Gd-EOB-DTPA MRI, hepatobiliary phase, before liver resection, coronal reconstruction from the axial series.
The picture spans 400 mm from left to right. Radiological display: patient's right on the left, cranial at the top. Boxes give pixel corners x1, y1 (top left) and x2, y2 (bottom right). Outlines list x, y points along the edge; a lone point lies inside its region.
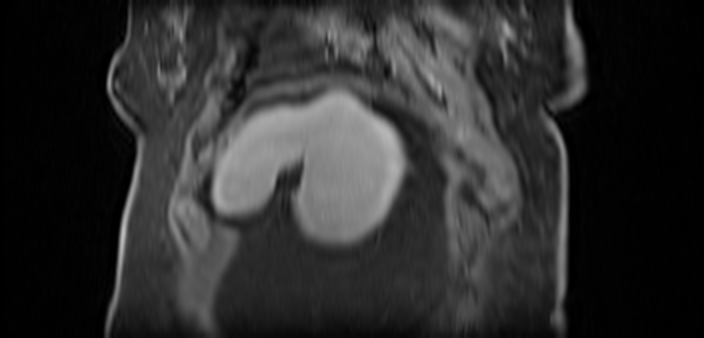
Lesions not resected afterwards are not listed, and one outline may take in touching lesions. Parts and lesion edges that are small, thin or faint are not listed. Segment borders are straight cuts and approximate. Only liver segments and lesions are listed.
{"segment 2": "outline 332,90 346,90 349,95 362,100 365,109 378,116 395,133 401,152 308,152 306,147 297,147 296,138 307,127 314,127 317,121 323,121 330,114", "segment 3": "outline 306,153 404,153 409,162 399,175 399,188 391,196 387,215 381,217 378,226 373,226 354,242 345,242 342,247 319,247 312,237 306,236 294,204", "segment 4": "outline 331,90 329,114 295,138 305,157 281,165 269,199 256,210 226,215 214,194 214,180 234,122 277,106 310,106"}